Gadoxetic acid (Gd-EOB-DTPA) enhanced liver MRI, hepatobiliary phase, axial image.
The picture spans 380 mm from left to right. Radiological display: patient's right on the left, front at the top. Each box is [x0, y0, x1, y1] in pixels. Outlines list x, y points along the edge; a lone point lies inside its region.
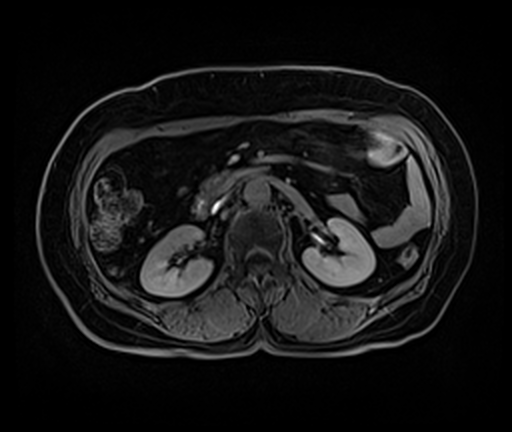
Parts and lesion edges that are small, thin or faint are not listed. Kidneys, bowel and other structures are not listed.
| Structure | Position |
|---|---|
| right paraspinal muscle group | [160, 290, 255, 339] |
| left paraspinal muscle group | [264, 282, 367, 339] |